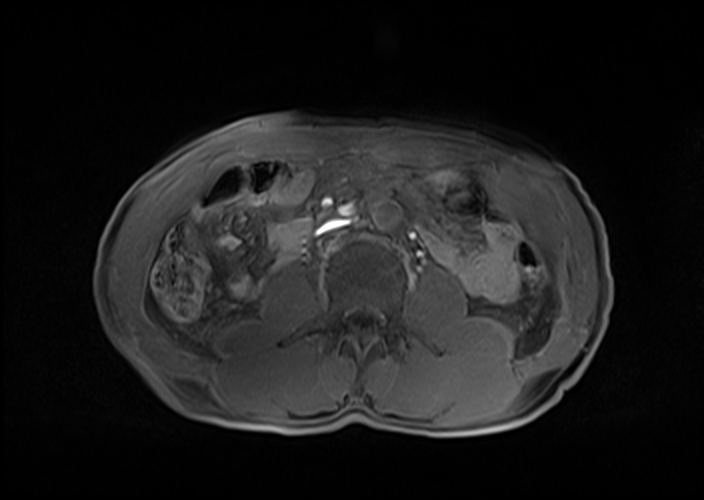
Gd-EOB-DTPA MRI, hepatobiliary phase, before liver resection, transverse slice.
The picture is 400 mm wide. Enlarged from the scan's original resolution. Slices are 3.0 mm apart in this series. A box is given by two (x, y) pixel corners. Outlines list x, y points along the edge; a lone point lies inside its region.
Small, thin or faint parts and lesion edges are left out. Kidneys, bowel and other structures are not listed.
{"right back muscle group (paraspinal)": "outline (290, 346) (303, 346) (309, 350) (314, 362) (324, 358) (347, 358) (351, 362) (347, 391) (327, 411) (320, 409) (315, 415) (296, 415) (293, 411) (280, 409) (277, 415) (260, 415) (232, 405) (216, 385) (218, 368) (275, 356)", "left back muscle group (paraspinal)": "outline (406, 348) (425, 348) (434, 358) (487, 356) (503, 362) (507, 370) (503, 403) (483, 417) (455, 423) (434, 423) (429, 413) (420, 413) (417, 417) (398, 417) (395, 411) (380, 413) (366, 391) (366, 368) (370, 362) (401, 364)"}